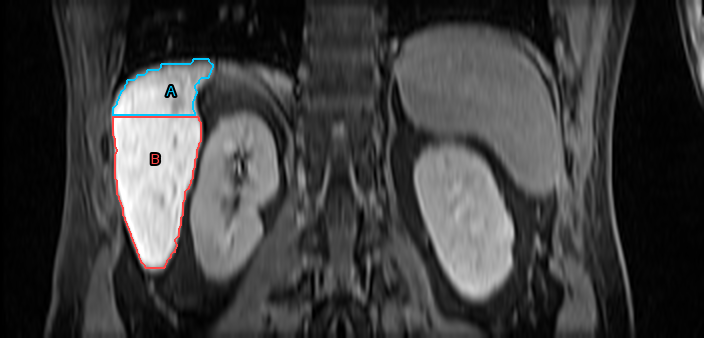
Gd-EOB-DTPA MRI, hepatobiliary phase, before liver resection, coronal reconstruction from the axial series, with lettered outlines.
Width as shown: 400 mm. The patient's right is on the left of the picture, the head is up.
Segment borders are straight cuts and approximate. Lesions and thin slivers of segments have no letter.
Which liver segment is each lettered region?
A: segment VII
B: segment VI